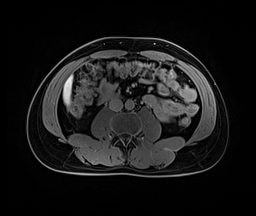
Gadoxetic acid (Gd-EOB-DTPA) enhanced liver MRI, hepatobiliary phase, transverse slice.
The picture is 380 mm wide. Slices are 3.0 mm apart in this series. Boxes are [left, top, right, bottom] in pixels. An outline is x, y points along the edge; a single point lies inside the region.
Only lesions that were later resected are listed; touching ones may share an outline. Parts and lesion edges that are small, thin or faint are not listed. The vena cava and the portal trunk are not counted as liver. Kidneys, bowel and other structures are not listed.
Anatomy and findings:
- Liver: outline 71,76 72,77 72,79 71,80 70,93 69,94 69,103 67,104 64,101 64,97 63,96 63,95 64,94 64,86 65,85 66,81
- Right paraspinal muscle group: outline 82,146 90,146 94,148 107,147 109,149 111,147 118,147 123,161 115,165 106,165 100,162 94,164 86,158 82,161 78,158 75,152 77,148
- Left paraspinal muscle group: outline 142,144 145,147 153,150 164,149 172,151 173,158 167,163 154,163 143,167 137,166 130,161 130,155 134,149 137,149
This slice passes through no resected lesion.